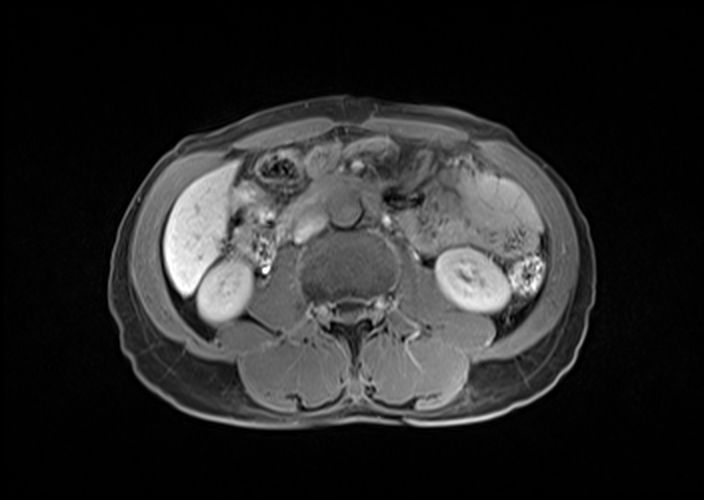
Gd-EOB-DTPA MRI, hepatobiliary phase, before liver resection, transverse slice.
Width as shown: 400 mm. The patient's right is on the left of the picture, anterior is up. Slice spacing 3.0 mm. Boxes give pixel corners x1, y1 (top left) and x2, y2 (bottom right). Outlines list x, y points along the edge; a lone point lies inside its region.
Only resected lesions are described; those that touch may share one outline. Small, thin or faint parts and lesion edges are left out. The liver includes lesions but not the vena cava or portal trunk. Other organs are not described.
Anatomy and findings:
- Liver: outline 228,164 235,168 235,175 229,186 225,237 221,238 223,247 199,285 189,295 180,295 170,279 164,257 168,216 186,188
- Right paraspinal musculature: outline 314,342 322,346 337,342 345,348 345,371 331,399 306,405 296,391 285,394 293,400 293,407 282,407 256,397 248,389 242,379 242,362 246,358 268,348 289,348
- Left paraspinal musculature: outline 372,338 435,340 463,358 465,377 449,399 435,405 416,405 418,398 431,393 416,393 401,403 384,401 376,395 360,361 362,346
No resected lesion lies on this slice.